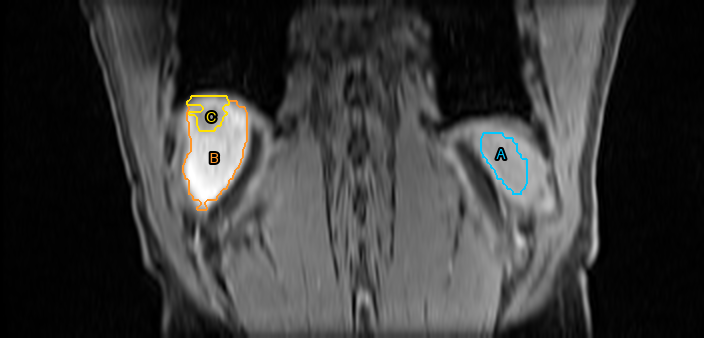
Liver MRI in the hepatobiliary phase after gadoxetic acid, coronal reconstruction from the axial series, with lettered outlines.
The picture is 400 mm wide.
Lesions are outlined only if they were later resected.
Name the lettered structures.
A: spleen
B: liver
C: hepatic lesion (later resected)